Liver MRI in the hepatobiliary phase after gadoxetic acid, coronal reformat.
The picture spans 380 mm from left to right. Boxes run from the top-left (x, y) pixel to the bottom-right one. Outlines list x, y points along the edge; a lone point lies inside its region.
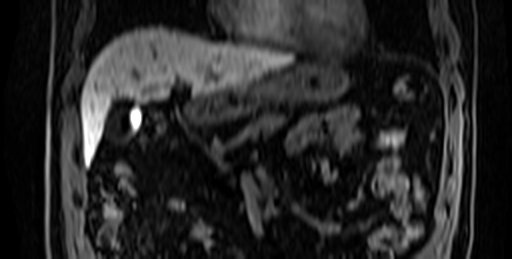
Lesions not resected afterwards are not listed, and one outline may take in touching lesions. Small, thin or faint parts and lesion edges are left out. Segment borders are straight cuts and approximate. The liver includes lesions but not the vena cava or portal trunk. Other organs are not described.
{"liver": "outline 153,24 172,32 188,32 211,45 257,45 291,53 293,59 236,88 204,96 192,95 190,80 175,80 164,100 119,96 107,106 101,136 87,161 82,94 90,69 102,49 123,32"}
No resected lesion lies on this slice.